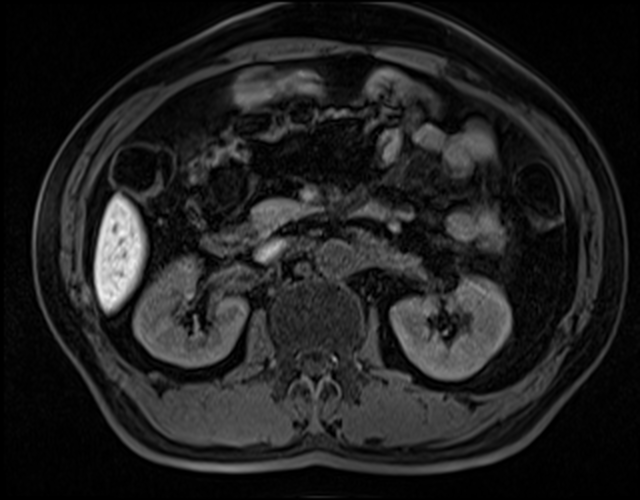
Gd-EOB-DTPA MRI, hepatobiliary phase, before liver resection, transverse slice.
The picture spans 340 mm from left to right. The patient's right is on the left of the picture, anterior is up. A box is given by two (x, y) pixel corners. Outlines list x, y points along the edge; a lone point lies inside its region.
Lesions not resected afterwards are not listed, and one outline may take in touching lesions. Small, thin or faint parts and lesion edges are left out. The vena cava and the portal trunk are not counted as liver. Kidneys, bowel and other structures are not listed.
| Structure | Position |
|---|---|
| liver | outline (118, 192) (141, 216) (147, 259) (143, 262) (145, 271) (137, 289) (113, 313) (108, 313) (98, 299) (94, 266) (102, 218) |
| right paraspinal musculature | outline (266, 378) (275, 380) (271, 397) (276, 402) (292, 392) (305, 394) (311, 402) (307, 415) (293, 422) (297, 433) (283, 445) (204, 443) (178, 433) (156, 409) (166, 390) (229, 388) (238, 382) (259, 384) |
| left paraspinal musculature | outline (370, 380) (397, 382) (408, 392) (453, 396) (469, 410) (473, 423) (459, 435) (421, 443) (388, 447) (379, 435) (352, 443) (344, 431) (344, 418) (326, 413) (326, 400) (339, 392) (350, 404) (357, 404) |